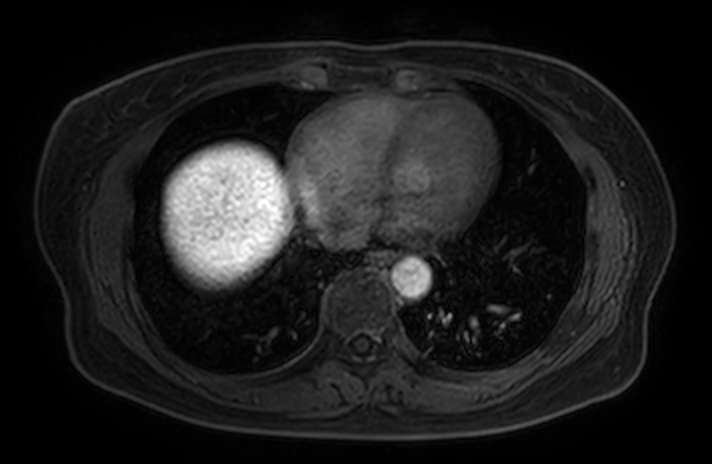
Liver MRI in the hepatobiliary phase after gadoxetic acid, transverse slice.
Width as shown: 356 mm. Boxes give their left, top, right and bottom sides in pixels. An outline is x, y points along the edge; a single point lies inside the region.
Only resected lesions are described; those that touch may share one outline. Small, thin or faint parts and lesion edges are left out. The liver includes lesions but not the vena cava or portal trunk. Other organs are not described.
The liver is seen at outline (216, 148) (249, 148) (265, 156) (275, 168) (287, 202) (287, 225) (275, 247) (245, 275) (227, 283) (200, 281) (172, 247) (166, 223) (166, 196) (172, 178) (188, 162).
This slice passes through no resected lesion.